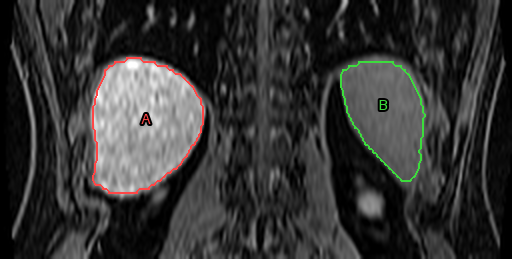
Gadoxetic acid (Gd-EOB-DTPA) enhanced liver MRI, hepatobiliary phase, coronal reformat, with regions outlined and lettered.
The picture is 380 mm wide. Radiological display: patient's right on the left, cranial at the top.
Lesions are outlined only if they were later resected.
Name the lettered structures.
A: liver
B: spleen